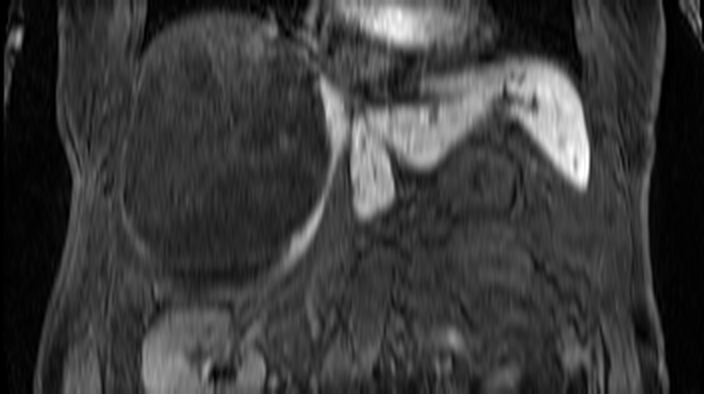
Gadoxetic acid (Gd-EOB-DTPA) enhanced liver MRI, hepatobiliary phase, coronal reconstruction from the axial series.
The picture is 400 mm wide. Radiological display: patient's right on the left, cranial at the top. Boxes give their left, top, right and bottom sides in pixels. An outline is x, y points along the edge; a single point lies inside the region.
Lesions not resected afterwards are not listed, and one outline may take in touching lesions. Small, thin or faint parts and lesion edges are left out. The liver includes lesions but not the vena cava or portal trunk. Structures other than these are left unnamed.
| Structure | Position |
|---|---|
| liver | outline (189, 12) (254, 12) (304, 43) (301, 60) (318, 62) (343, 93) (349, 123) (391, 92) (544, 55) (579, 93) (587, 189) (560, 177) (518, 116) (495, 110) (428, 171) (387, 147) (395, 201) (359, 221) (352, 149) (343, 147) (315, 238) (258, 301) (159, 301) (122, 226) (122, 136) (152, 38) |
| hepatic lesion | left=120, top=31, right=333, bottom=301; longest diameter 167 mm here; hypointense relative to the liver |